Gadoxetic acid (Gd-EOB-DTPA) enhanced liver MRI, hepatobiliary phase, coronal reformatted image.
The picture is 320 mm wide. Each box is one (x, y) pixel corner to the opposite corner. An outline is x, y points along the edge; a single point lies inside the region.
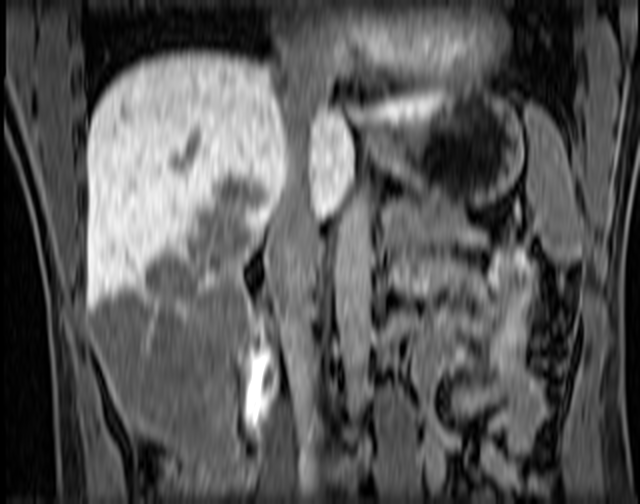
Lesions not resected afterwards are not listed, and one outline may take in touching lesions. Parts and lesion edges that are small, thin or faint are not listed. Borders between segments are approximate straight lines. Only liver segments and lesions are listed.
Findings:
- S1: outline 324,106 327,112 338,112 349,127 353,173 339,208 331,209 328,216 317,216 304,180 304,148 310,120
- S2: outline 413,91 436,91 443,103 430,118 415,118 412,125 395,125 392,118 378,117 380,106 386,105 389,98 410,98
- S5: outline 90,189 261,189 267,215 243,278 251,320 267,327 249,328 231,351 241,365 231,372 231,397 241,407 235,432 244,461 179,461 154,440 130,439 84,327
- S8: outline 177,49 214,49 217,56 242,56 245,63 265,64 269,89 281,113 287,148 287,173 280,188 90,188 90,127 104,92 127,70 134,70 137,63 148,63 151,56 174,56
- Hepatic lesion: outline 215,189 251,218 245,299 249,320 267,327 249,328 231,351 245,460 179,461 130,439 84,323 95,287 136,287 159,252 188,257 192,211 212,210; lying in S5; longest diameter 138 mm here; darker than the surrounding parenchyma